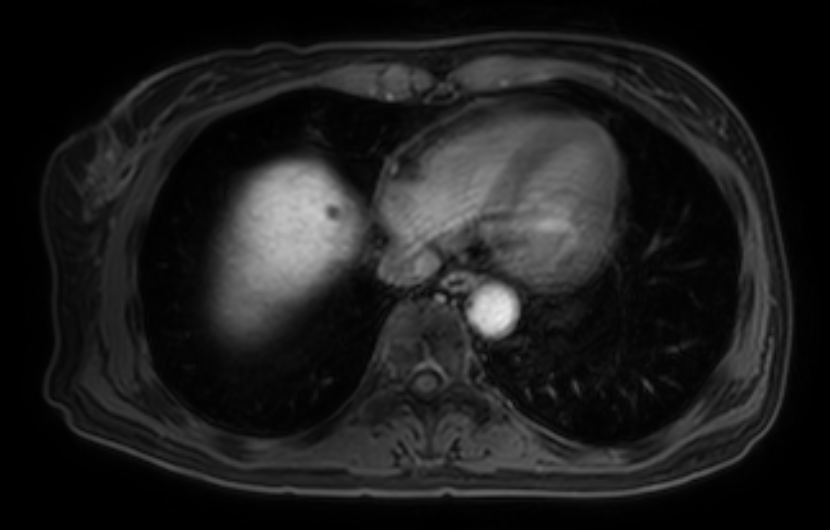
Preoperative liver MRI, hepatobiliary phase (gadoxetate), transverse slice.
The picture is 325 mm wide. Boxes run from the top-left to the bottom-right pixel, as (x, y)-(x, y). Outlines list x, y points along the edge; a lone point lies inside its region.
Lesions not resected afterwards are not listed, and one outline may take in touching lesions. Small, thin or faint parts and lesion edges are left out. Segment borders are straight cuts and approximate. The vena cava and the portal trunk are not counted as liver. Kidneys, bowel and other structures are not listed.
The liver lies at (220, 163)-(348, 331).
No lesion that was later resected is cut by this slice.